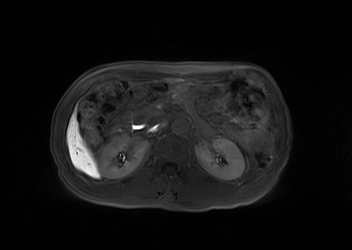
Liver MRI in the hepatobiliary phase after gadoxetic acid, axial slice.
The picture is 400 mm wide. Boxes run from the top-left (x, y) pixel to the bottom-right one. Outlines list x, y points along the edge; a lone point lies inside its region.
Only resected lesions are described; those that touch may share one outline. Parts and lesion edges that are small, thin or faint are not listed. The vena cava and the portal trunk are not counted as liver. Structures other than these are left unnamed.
The liver lies at outline 74,108 76,108 76,120 80,135 82,137 83,143 90,151 96,163 99,177 93,177 77,167 71,158 67,142 67,128. Right paraspinal muscle group: (142, 186). Left paraspinal muscle group: (196, 189).